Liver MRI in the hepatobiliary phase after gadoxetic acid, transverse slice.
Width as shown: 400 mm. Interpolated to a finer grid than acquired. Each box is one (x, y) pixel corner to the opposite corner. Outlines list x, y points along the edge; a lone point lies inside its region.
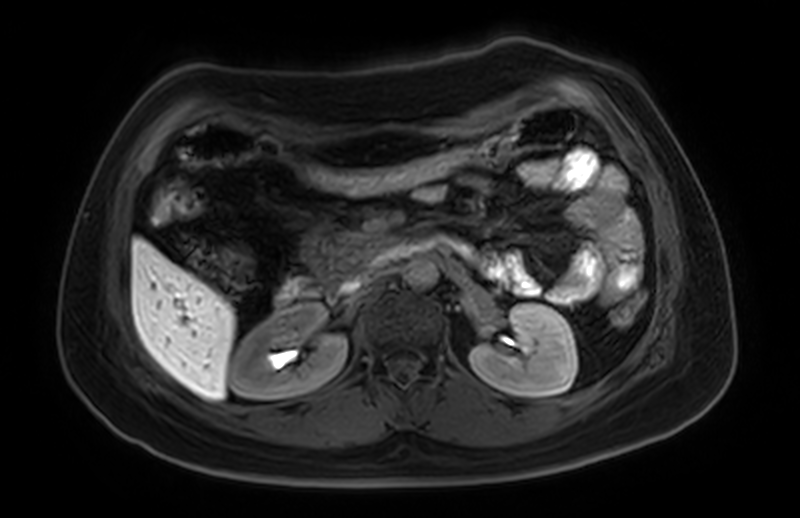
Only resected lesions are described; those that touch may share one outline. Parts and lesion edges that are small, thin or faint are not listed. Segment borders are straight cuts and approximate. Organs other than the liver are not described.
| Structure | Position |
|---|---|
| segment 5 | outline 134,240 147,242 174,266 207,286 227,307 132,307 |
| segment 6 | outline 174,306 227,308 231,312 233,335 221,397 206,397 184,385 144,345 136,327 134,308 |
No lesion that was later resected is cut by this slice.